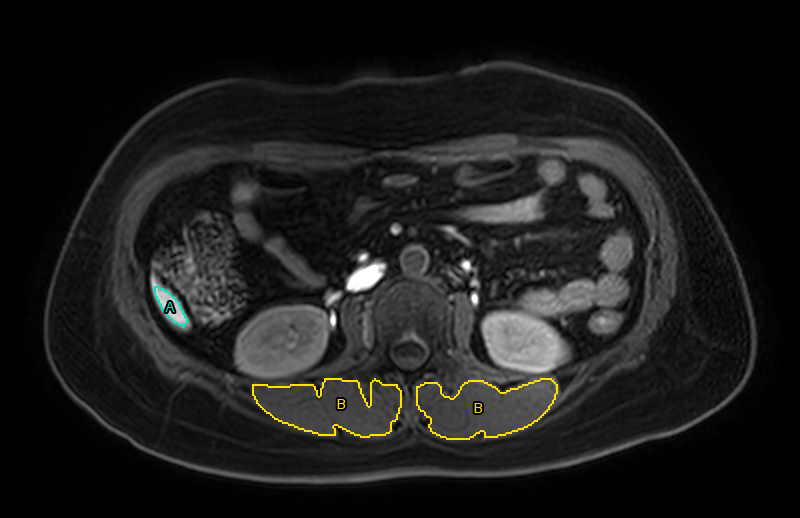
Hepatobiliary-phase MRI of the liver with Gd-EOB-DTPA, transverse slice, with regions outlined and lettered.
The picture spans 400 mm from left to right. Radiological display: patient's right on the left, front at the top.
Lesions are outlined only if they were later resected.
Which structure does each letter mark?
A: liver
B: paraspinal muscle group (erector spinae)